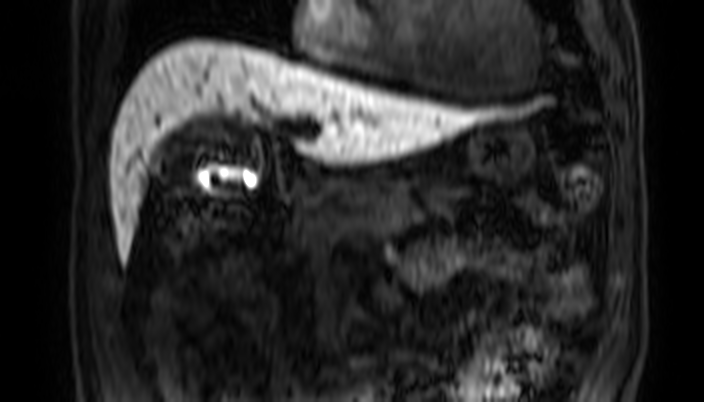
Gadoxetic acid (Gd-EOB-DTPA) enhanced liver MRI, hepatobiliary phase, coronal reformatted image.
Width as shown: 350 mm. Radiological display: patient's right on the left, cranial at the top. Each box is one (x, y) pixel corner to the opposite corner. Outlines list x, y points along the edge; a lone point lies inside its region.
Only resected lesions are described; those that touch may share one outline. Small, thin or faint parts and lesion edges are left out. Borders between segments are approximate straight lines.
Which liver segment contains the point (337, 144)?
Segment III.
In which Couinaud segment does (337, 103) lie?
Segment II.
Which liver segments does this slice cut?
Segments II, III, IV, V and VIII.